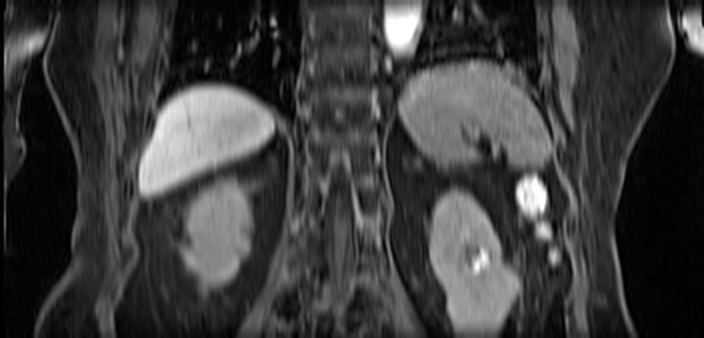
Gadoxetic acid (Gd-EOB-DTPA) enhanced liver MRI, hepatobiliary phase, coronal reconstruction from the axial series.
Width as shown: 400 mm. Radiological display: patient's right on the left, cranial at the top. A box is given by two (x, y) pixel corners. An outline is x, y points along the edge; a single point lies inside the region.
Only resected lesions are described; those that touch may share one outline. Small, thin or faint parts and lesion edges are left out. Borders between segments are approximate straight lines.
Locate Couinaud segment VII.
(146, 85)-(273, 153).
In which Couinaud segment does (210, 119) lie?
Couinaud segment VII.
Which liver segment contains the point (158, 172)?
Couinaud segment VI.
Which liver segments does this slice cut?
Couinaud segments VI and VII.